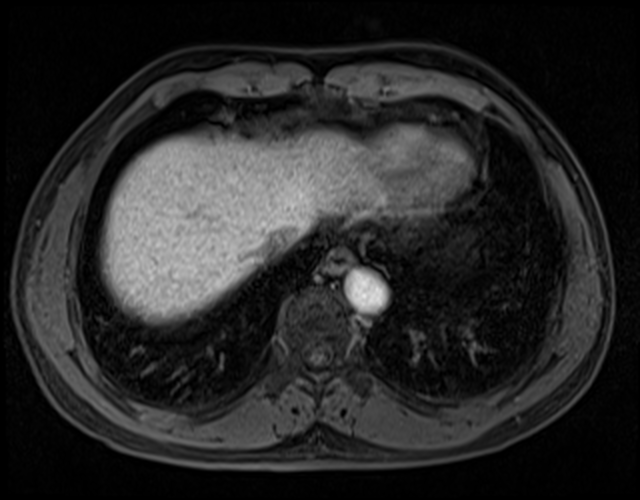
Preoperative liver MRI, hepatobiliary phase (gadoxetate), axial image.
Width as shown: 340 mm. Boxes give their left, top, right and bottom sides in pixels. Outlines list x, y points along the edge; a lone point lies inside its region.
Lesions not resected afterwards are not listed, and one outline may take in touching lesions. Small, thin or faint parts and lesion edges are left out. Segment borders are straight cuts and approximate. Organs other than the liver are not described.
Findings:
- Segment II: (333, 177)
- Segment IV: (262, 180)
- Segment VII: (156, 289)
- Segment VIII: (157, 214)
No resected lesion lies on this slice.